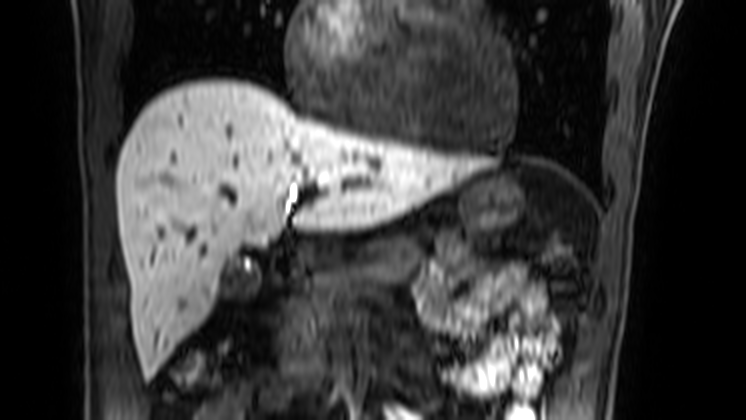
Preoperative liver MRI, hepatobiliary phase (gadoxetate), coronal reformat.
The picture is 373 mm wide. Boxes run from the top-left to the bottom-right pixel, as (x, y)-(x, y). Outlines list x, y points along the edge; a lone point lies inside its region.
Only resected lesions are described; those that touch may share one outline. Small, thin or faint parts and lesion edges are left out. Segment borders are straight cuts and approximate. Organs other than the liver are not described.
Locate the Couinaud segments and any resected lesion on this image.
Segment II lies at (308, 124)-(501, 187). Segment III lies at (292, 188)-(451, 231). Segment IV lies at outline (234, 80) (260, 84) (267, 92) (280, 96) (295, 116) (313, 123) (307, 137) (309, 183) (289, 197) (287, 214) (268, 239) (258, 243) (243, 239) (232, 255) (226, 238) (232, 205) (224, 173) (230, 170) (230, 93). Segment V: (120, 212)-(231, 383). Segment VIII lies at (118, 76)-(233, 211).